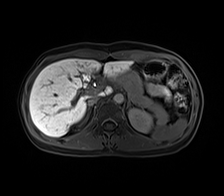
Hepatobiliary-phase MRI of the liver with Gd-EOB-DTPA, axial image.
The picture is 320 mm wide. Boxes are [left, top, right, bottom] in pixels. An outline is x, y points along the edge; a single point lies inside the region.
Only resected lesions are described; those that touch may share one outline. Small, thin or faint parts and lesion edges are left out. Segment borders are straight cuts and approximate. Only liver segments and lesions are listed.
{"Couinaud segment I": "[100, 87, 111, 95]", "Couinaud segment III": "[104, 61, 133, 76]", "Couinaud segment IV": "outline 72,59 94,60 100,64 100,66 98,69 93,71 82,71 77,68 72,61", "Couinaud segment V": "outline 67,59 70,59 76,67 78,72 76,76 79,78 81,82 81,85 76,90 76,92 72,98 32,91 34,82 43,69 53,63", "Couinaud segment VI": "[29, 92, 85, 136]"}